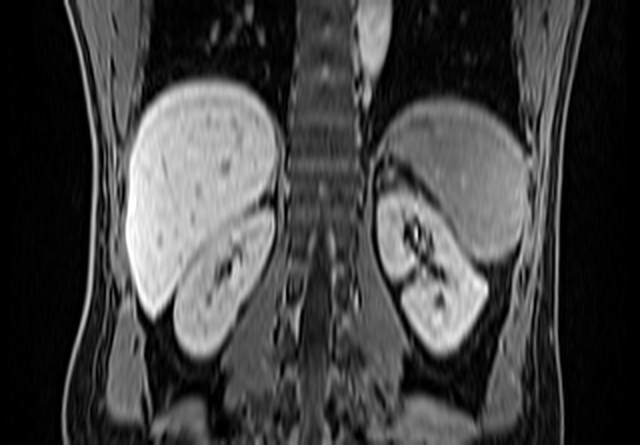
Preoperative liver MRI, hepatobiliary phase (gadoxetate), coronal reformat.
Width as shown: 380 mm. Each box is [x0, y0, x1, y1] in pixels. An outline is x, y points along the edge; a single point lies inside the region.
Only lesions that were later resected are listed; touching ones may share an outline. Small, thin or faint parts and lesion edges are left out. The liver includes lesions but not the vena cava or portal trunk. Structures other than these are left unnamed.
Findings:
- Liver: outline 193,76 222,76 225,81 238,81 241,86 254,91 269,117 275,155 259,200 245,206 237,216 231,216 212,237 205,237 191,249 189,261 181,269 165,307 156,318 149,318 130,276 132,269 126,246 130,153 144,112 160,92 175,81 190,81
- Spleen: outline 417,101 464,101 507,127 511,150 523,163 523,200 506,257 496,262 475,257 444,198 394,155 398,147 410,145 404,137 416,137 421,126 432,125 414,115 394,125
This slice passes through no resected lesion.